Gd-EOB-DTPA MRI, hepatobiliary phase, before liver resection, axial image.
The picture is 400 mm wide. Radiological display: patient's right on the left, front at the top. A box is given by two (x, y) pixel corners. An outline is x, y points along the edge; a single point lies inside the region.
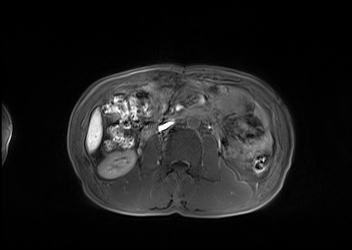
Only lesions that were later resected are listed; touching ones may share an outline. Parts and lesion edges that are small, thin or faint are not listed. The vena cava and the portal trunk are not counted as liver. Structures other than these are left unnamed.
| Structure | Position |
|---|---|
| liver | outline (97, 108) (99, 109) (101, 116) (100, 124) (102, 127) (102, 135) (98, 147) (93, 152) (89, 152) (86, 148) (86, 136) (90, 120) |
| right paraspinal musculature | outline (149, 176) (156, 177) (158, 182) (169, 181) (173, 185) (172, 191) (169, 195) (169, 200) (164, 207) (141, 209) (128, 208) (120, 202) (114, 200) (110, 195) (108, 188) (110, 185) (137, 181) |
| left paraspinal musculature | outline (201, 180) (212, 183) (243, 182) (251, 190) (252, 197) (247, 204) (234, 208) (189, 208) (184, 199) (184, 185) (187, 183) (197, 185) |
This slice passes through no resected lesion.